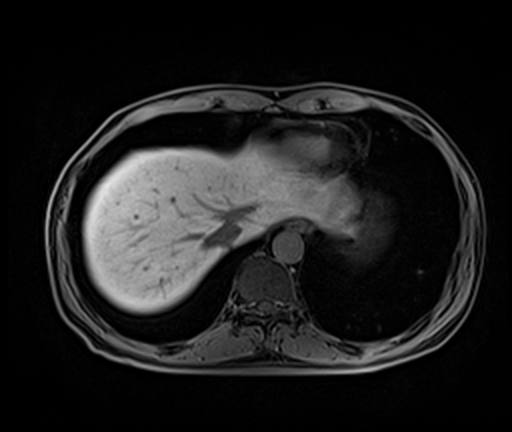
Gadoxetic acid (Gd-EOB-DTPA) enhanced liver MRI, hepatobiliary phase, transverse slice.
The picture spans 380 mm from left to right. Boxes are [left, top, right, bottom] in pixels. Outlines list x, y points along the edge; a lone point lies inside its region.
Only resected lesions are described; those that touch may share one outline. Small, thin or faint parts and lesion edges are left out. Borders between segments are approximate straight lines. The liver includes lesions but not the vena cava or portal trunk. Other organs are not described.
Anatomy and findings:
- Liver: [84, 146, 353, 311]
No lesion that was later resected is cut by this slice.